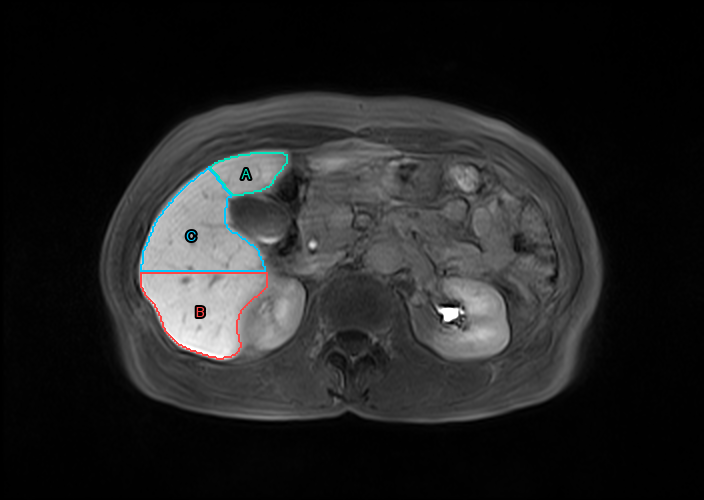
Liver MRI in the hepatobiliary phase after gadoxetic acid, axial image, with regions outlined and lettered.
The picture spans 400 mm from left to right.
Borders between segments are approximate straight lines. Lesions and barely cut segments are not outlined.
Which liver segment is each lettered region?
A: S4
B: S6
C: S5